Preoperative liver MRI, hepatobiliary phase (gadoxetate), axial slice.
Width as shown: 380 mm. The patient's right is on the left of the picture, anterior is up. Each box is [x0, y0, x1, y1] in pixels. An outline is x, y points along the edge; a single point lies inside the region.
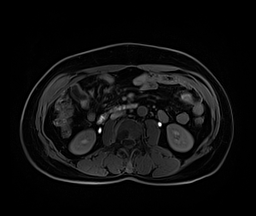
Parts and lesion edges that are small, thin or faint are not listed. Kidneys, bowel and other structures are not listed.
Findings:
- Right back muscle group (paraspinal): [77, 153, 126, 176]
- Left back muscle group (paraspinal): [137, 152, 179, 176]